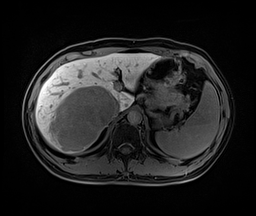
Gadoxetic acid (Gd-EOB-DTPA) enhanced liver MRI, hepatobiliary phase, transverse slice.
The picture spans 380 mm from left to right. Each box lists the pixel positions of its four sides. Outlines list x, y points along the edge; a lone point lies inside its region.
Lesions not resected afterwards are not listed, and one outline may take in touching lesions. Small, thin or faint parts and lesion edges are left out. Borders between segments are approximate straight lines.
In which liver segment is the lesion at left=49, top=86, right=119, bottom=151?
S7 with extension into S8.
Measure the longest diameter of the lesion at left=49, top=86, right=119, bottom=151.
About 113 mm.
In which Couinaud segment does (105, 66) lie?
S4.
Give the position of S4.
Outline (113, 53) (118, 53) (118, 66) (113, 71) (113, 74) (116, 78) (112, 81) (112, 88) (110, 90) (89, 61) (88, 58) (101, 57).
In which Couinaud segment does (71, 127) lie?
S7.
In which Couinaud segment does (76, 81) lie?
S8.
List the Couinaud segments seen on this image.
S1, S3, S4, S7 and S8.
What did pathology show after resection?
Hepatocellular carcinoma.